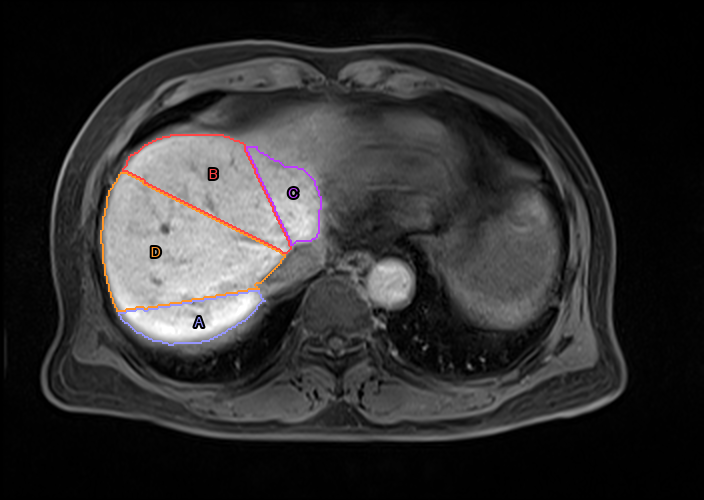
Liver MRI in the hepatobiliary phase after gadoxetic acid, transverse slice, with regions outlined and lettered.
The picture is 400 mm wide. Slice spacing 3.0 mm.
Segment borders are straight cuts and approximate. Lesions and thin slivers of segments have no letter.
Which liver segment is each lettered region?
A: segment VII (right posterior section, superior)
B: segment IV (left medial section)
C: segment II (left lateral section, superior)
D: segment VIII (right anterior section, superior)